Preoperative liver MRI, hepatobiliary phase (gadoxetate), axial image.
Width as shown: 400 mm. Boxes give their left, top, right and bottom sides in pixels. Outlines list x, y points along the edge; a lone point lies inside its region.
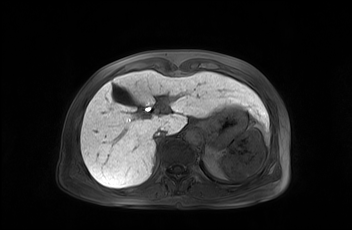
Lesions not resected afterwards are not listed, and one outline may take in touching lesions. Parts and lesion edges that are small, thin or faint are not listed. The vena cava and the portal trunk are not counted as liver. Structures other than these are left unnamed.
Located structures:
- Liver: left=81, top=70, right=269, bottom=187
- Spleen: left=218, top=129, right=262, bottom=178
No lesion that was later resected is cut by this slice.